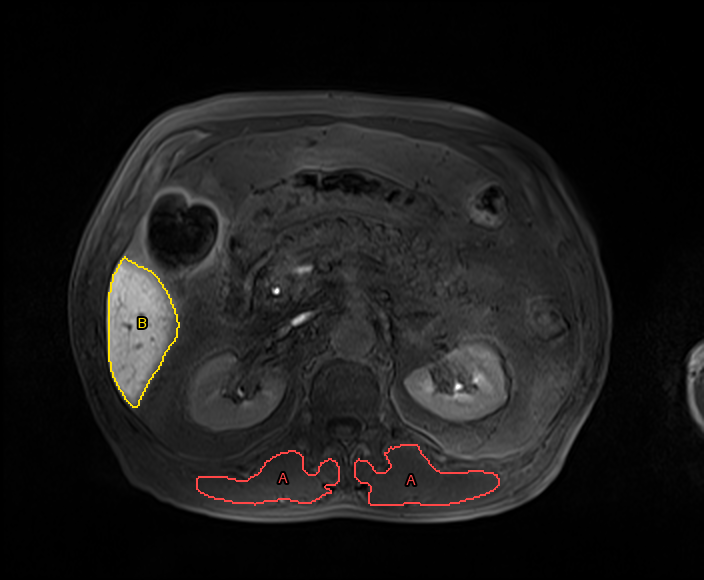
Liver MRI in the hepatobiliary phase after gadoxetic acid, transverse slice, with regions outlined and lettered.
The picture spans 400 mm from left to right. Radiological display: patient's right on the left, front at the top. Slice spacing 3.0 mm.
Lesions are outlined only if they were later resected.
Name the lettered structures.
A: paraspinal muscle group
B: liver